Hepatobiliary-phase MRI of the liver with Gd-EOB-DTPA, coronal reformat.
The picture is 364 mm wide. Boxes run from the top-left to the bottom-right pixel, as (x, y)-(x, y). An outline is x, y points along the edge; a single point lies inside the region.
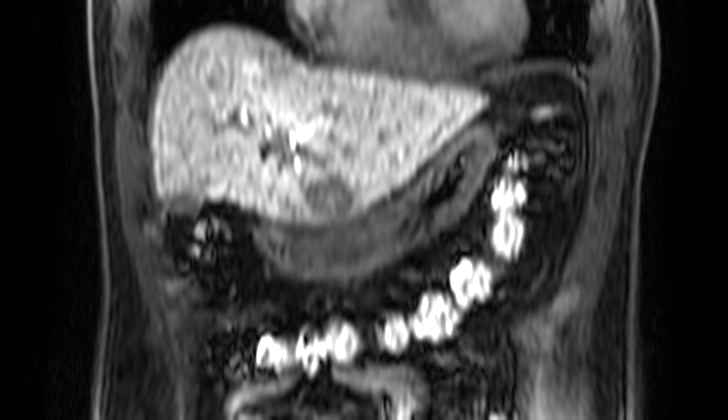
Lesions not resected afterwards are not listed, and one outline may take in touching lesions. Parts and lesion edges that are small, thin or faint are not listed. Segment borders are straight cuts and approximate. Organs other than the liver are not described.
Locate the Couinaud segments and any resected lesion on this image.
Couinaud segment II lies at outline (298, 60) (307, 68) (370, 68) (373, 72) (408, 76) (425, 84) (452, 84) (474, 92) (481, 106) (458, 127) (286, 127) (284, 121) (294, 106) (290, 101) (296, 86). Couinaud segment III lies at outline (285, 128) (455, 130) (402, 183) (353, 211) (348, 219) (307, 223) (304, 219) (277, 219) (246, 203) (272, 174) (268, 149) (292, 146) (292, 137). Couinaud segment IV: outline (209, 28) (254, 32) (297, 60) (285, 127) (265, 135) (259, 149) (271, 161) (271, 174) (245, 203) (198, 191) (164, 194) (174, 186) (188, 134) (172, 102) (174, 57). Couinaud segment V: outline (154, 124) (179, 124) (187, 133) (181, 141) (185, 146) (177, 157) (175, 178) (171, 181) (173, 186) (168, 191) (161, 191) (156, 182) (152, 146). Couinaud segment VIII is seen at outline (173, 60) (173, 78) (175, 82) (171, 90) (175, 94) (171, 97) (171, 102) (177, 109) (175, 114) (181, 118) (179, 123) (154, 123) (156, 101) (160, 85) (166, 69). The hepatic lesion occupies (306, 172)-(353, 219), in Couinaud segment III, 27 mm across on this slice, hypointense relative to the liver.